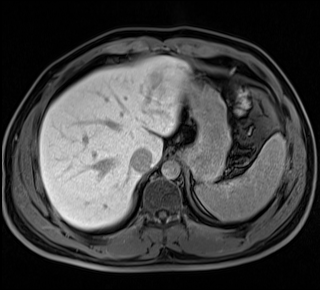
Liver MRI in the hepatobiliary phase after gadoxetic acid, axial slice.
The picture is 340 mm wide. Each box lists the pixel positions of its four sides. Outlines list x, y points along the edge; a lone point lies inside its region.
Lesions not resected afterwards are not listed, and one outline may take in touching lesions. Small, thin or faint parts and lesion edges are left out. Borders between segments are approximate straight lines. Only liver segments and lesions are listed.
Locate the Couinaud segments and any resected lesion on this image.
S1 occupies outline (142, 130) (146, 130) (155, 134) (162, 140) (161, 156) (152, 167) (150, 167) (152, 162) (151, 153) (144, 148) (138, 148) (136, 143) (137, 135). S2 lies at outline (157, 56) (169, 56) (181, 60) (188, 67) (188, 81) (179, 97) (175, 125) (166, 135) (160, 135) (145, 127) (137, 67) (138, 62). S4: outline (135, 64) (137, 68) (144, 123) (144, 129) (138, 132) (135, 140) (70, 88) (96, 71). S7 occupies outline (120, 161) (129, 161) (131, 167) (139, 174) (139, 178) (131, 192) (129, 206) (121, 218) (107, 225) (83, 228) (72, 224) (59, 213) (46, 190) (42, 178) (41, 164). S8 occupies outline (68, 89) (70, 89) (135, 141) (137, 148) (129, 160) (40, 163) (40, 135) (43, 121) (52, 104). The hepatic lesion occupies outline (153, 69) (154, 69) (157, 72) (160, 72) (162, 69) (163, 70) (162, 80) (154, 89) (151, 88) (151, 84) (147, 78) (147, 75) (149, 74) (153, 70), in S2, measuring 24 mm on this slice.